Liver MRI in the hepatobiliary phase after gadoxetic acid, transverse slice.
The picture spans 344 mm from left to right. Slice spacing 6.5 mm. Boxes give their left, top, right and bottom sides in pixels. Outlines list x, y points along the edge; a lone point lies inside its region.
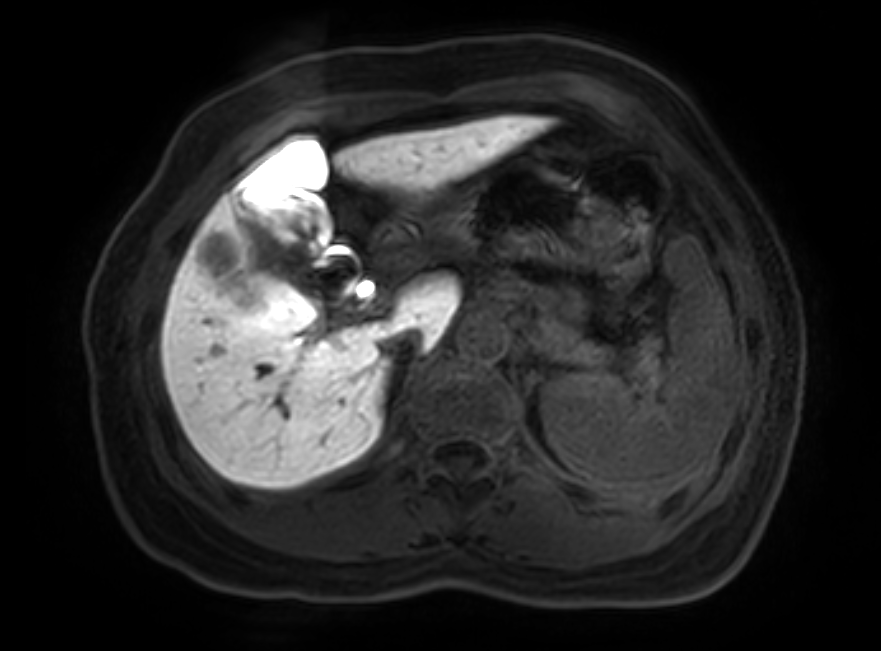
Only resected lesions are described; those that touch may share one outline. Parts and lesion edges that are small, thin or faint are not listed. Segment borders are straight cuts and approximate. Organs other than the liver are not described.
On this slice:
- Segment I (caudate lobe): outline (435, 274) (453, 277) (461, 290) (456, 310) (435, 346) (422, 353) (423, 338) (411, 329) (382, 336) (377, 326) (391, 319) (403, 290)
- Segment III (left lateral section, inferior): left=336, top=115, right=546, bottom=189
- Segment V (right anterior section, inferior): outline (228, 193) (239, 232) (249, 243) (245, 268) (291, 285) (315, 311) (316, 317) (296, 335) (303, 341) (318, 341) (347, 329) (376, 326) (382, 334) (373, 348) (169, 391) (162, 331) (171, 289) (219, 199)
- Segment VI (right posterior section, inferior): outline (375, 347) (381, 371) (376, 436) (353, 459) (291, 486) (256, 486) (219, 472) (191, 442) (170, 394)
- Hepatic lesion: left=197, top=230, right=240, bottom=278; in segment V; 20 mm across on this slice; hypointense to the surrounding liver